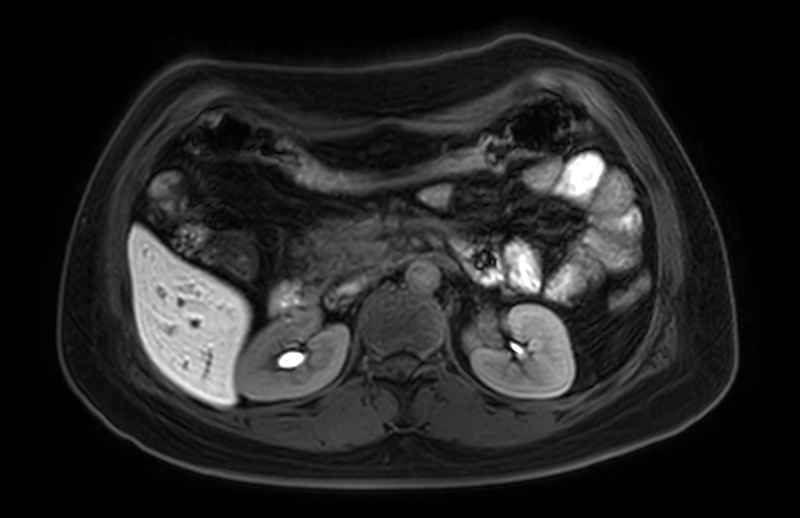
Liver MRI in the hepatobiliary phase after gadoxetic acid, axial slice.
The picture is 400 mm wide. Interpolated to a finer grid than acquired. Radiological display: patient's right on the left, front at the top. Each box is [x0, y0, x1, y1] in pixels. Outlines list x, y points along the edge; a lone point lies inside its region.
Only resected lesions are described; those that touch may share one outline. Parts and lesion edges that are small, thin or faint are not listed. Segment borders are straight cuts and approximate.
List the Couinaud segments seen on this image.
Segments V and VI.
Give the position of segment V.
Outline 136,226 151,234 174,258 233,290 243,305 162,303 134,307 128,238.
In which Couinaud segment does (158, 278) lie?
Segment V.